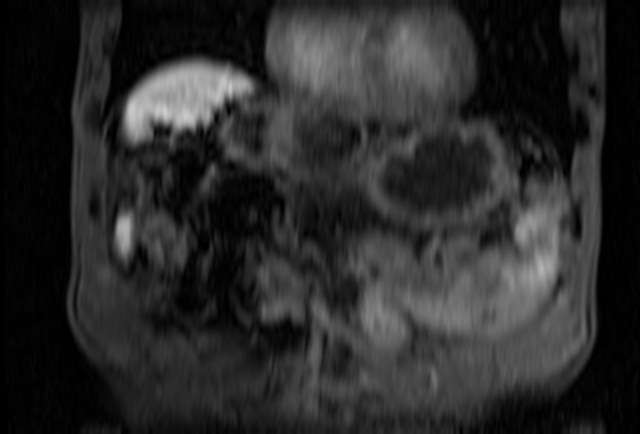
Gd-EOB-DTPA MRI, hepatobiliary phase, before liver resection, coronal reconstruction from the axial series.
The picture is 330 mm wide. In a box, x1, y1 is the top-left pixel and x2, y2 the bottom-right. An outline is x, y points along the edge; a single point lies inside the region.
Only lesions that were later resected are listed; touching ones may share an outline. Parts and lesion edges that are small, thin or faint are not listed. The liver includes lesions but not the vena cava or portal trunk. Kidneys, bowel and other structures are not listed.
{"liver": "outline 123,210 131,211 131,215 135,218 135,222 137,225 136,230 133,232 135,242 131,245 131,256 130,257 117,257 116,256 116,252 118,249 118,245 116,242 118,218 122,215 and outline 187,54 230,61 233,68 253,76 259,93 250,101 227,101 225,113 215,114 204,128 183,128 180,135 174,128 155,128 152,141 123,148 118,130 126,96 147,68 184,61"}